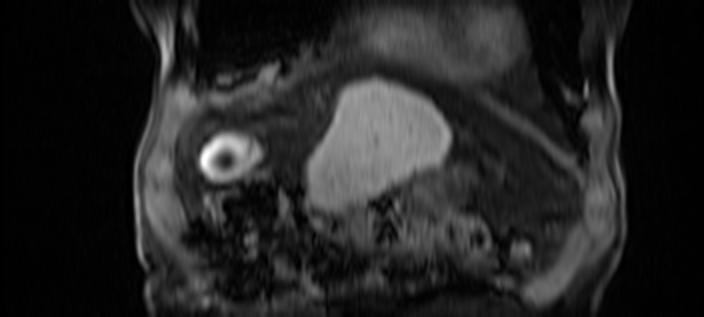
Hepatobiliary-phase MRI of the liver with Gd-EOB-DTPA, coronal reformatted image.
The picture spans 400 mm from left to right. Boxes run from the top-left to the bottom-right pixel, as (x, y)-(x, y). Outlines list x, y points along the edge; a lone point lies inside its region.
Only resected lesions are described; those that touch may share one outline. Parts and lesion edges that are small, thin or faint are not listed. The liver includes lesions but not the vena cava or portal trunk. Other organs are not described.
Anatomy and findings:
- Liver: outline (363, 79) (392, 79) (403, 90) (422, 95) (441, 117) (449, 141) (436, 163) (411, 168) (408, 173) (401, 173) (398, 179) (389, 179) (383, 194) (371, 194) (364, 205) (351, 205) (348, 210) (317, 210) (314, 205) (306, 204) (310, 199) (306, 186) (312, 159) (328, 135) (342, 91) (348, 85) (360, 85)
This slice passes through no resected lesion.